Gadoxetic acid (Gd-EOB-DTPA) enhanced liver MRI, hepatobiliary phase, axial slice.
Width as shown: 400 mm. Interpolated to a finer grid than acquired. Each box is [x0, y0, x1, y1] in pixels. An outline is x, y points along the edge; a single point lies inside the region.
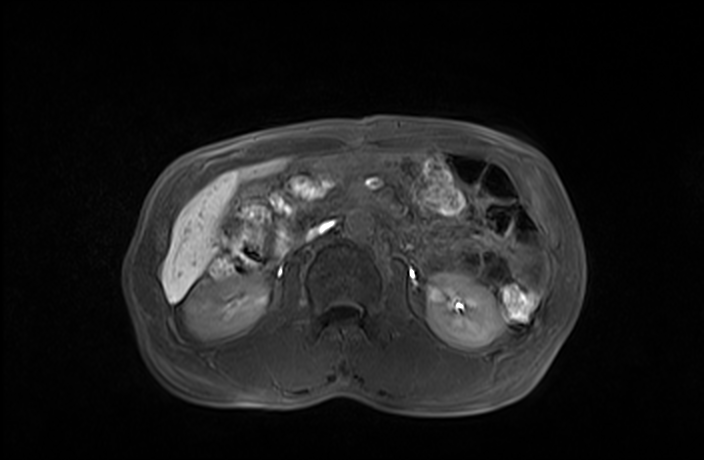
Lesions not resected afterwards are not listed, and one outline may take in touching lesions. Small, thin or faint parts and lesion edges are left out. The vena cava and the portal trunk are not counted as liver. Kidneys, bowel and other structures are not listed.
{"liver": "outline 274,158 287,158 277,173 259,179 250,177 233,190 213,232 209,265 177,303 170,303 160,281 160,266 168,255 172,230 184,206 218,174 259,166", "right back muscle group (paraspinal)": "(280, 362)", "left back muscle group (paraspinal)": "(405, 367)"}
This slice passes through no resected lesion.